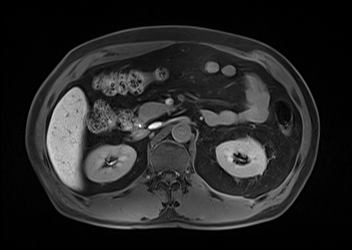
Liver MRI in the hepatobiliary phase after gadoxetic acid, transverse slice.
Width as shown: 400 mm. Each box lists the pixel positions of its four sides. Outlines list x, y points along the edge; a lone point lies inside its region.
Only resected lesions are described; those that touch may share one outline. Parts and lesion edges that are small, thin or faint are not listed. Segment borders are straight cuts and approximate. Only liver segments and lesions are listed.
Findings:
- S5: left=48, top=87, right=86, bottom=132
- S6: left=47, top=133, right=81, bottom=189
No lesion that was later resected is cut by this slice.